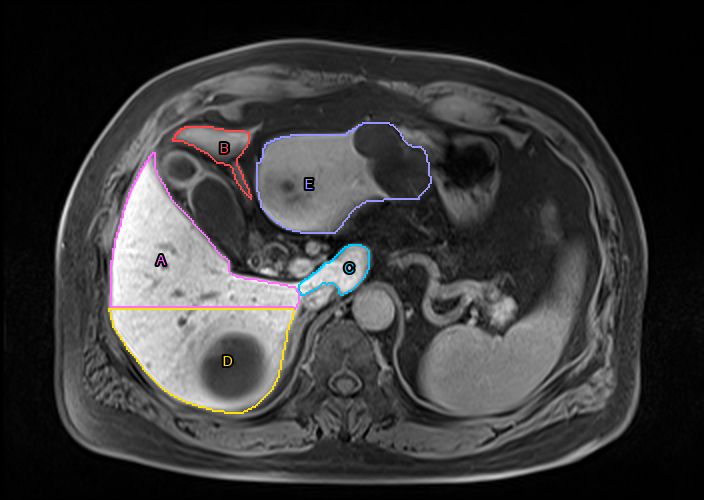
Preoperative liver MRI, hepatobiliary phase (gadoxetate), axial image, with lettered outlines.
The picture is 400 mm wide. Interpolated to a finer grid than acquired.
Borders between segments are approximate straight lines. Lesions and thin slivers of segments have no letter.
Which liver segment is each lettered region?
A: Couinaud segment V
B: Couinaud segment IV
C: Couinaud segment I
D: Couinaud segment VI
E: Couinaud segment III